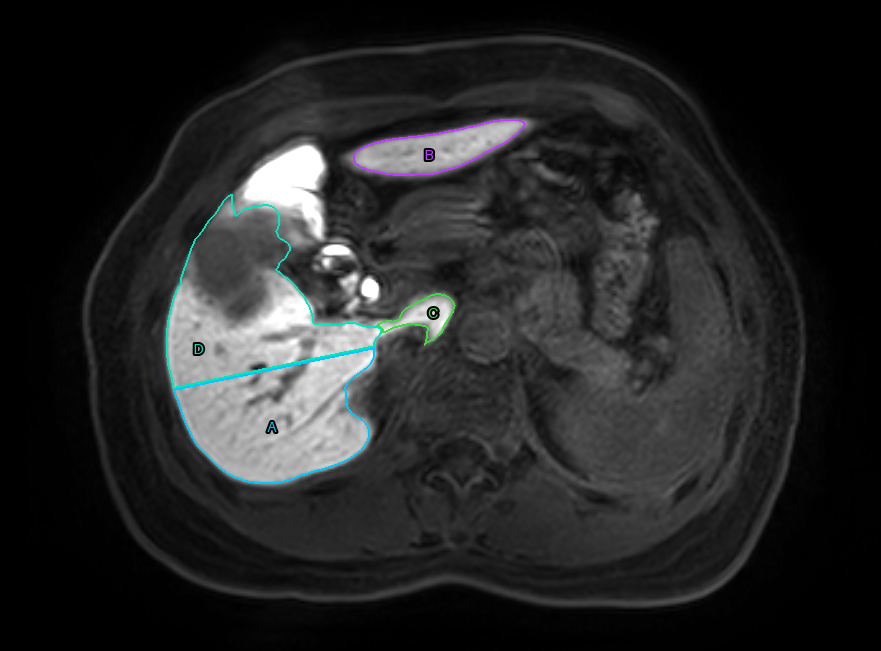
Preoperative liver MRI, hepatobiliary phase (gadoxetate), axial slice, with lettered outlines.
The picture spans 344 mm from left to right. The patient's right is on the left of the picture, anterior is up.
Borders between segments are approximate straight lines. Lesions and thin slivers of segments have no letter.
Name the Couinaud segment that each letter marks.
A: segment VI (right posterior section, inferior)
B: segment III (left lateral section, inferior)
C: segment I (caudate lobe)
D: segment V (right anterior section, inferior)